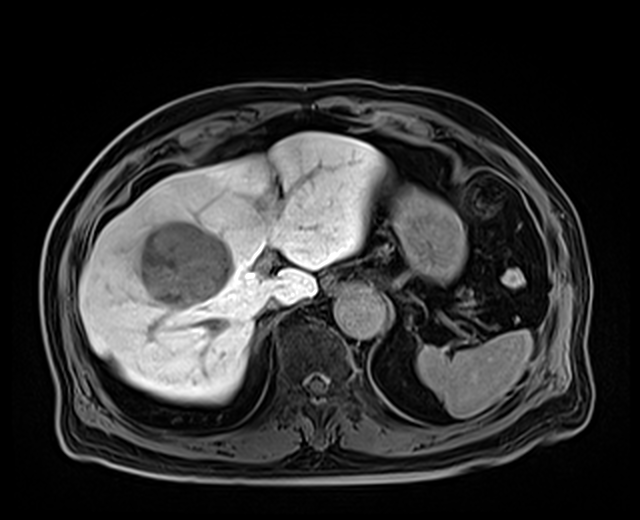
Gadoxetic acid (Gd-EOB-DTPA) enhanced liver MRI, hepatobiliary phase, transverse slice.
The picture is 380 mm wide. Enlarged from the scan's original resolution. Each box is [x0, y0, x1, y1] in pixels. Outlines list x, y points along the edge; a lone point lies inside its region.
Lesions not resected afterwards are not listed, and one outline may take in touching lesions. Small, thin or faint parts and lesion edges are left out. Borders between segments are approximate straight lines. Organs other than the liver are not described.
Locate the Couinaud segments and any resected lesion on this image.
Segment I is seen at (291, 285). Segment III lies at (328, 181). Segment IV: (237, 202). Segment VII lies at (190, 360). Segment VIII: (152, 261). The liver lesion occupies [142, 220, 233, 309], in segment VIII, longest diameter 57 mm here, hypointense to the surrounding liver.